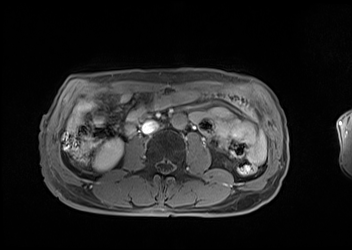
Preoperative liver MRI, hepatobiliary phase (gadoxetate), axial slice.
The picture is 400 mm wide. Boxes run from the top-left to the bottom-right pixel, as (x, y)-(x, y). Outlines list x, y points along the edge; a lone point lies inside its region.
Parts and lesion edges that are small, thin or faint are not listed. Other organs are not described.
{"right back muscle group (paraspinal)": "(94, 178)-(158, 206)", "left back muscle group (paraspinal)": "(165, 181)-(227, 206)"}